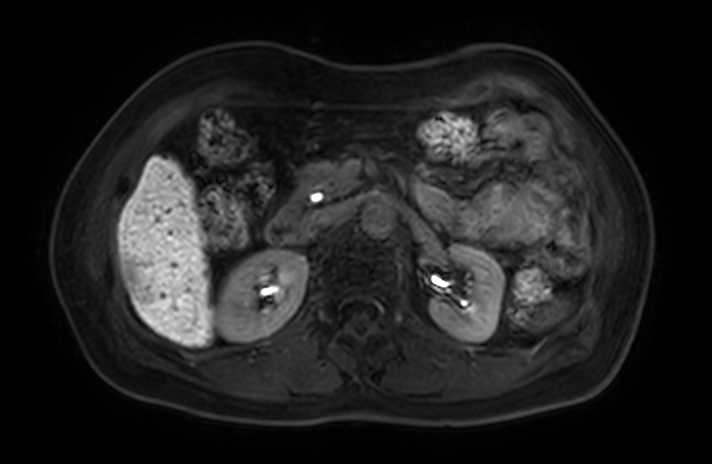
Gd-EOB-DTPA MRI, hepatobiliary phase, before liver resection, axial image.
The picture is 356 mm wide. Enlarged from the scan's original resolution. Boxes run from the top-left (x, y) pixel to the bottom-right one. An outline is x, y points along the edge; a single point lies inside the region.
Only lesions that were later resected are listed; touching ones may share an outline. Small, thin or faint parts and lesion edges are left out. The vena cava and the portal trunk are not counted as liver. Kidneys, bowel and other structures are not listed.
The liver occupies (120, 158) to (209, 345). The right paraspinal muscle group occupies (212, 338) to (355, 399). The left paraspinal muscle group lies at (376, 338) to (525, 395). The liver lesion occupies (124, 258) to (151, 303), 26 mm across on this slice, hypointense to the surrounding liver.